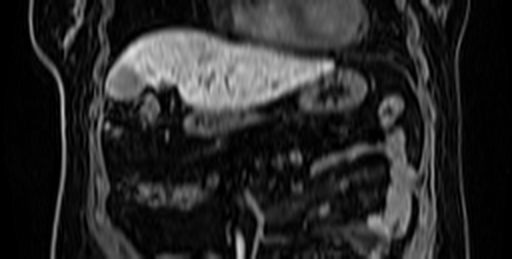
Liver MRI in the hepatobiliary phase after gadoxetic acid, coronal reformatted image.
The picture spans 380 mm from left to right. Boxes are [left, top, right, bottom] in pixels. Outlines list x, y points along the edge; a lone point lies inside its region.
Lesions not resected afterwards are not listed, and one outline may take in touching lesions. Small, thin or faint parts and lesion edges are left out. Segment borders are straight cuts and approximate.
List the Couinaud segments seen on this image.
Couinaud segments II, III and IV.
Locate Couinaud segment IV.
Outline 167,28 188,28 190,32 205,33 209,47 203,71 198,76 182,84 159,84 157,87 143,84 136,76 121,76 116,84 110,83 116,61 135,40 149,32 165,32.
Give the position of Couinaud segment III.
Outline 185,81 303,83 273,96 270,100 265,100 263,104 253,104 251,108 219,108 217,112 210,112 208,108 194,108 192,104 188,104 178,87.
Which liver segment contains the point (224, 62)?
Couinaud segment II.
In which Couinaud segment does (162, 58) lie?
Couinaud segment IV.